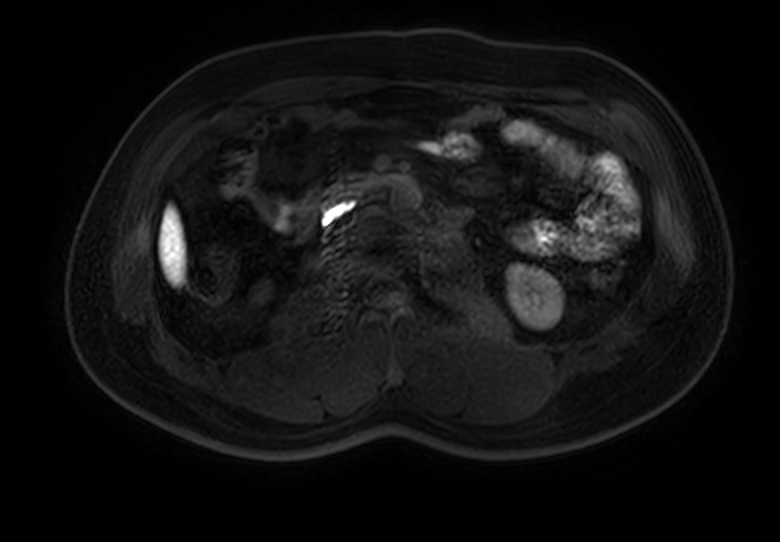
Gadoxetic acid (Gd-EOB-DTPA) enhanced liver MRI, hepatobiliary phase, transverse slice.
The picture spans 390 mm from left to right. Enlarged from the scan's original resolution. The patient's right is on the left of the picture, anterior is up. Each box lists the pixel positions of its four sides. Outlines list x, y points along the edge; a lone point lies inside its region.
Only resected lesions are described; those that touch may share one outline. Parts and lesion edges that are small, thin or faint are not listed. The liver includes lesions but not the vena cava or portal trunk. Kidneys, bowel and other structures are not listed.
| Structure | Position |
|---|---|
| liver | outline (168, 200) (175, 202) (179, 208) (187, 250) (185, 261) (189, 262) (189, 273) (179, 289) (174, 289) (166, 281) (160, 267) (160, 214) (164, 202) |
| right paraspinal muscle group (erector spinae) | outline (364, 324) (379, 324) (385, 332) (387, 377) (361, 409) (351, 415) (326, 417) (319, 423) (292, 423) (260, 413) (232, 393) (232, 376) (270, 352) (302, 340) (339, 336) |
| left paraspinal muscle group (erector spinae) | outline (434, 328) (453, 328) (520, 350) (543, 352) (551, 358) (553, 370) (547, 399) (521, 421) (503, 425) (452, 421) (430, 413) (404, 375) (402, 346) (406, 334) |